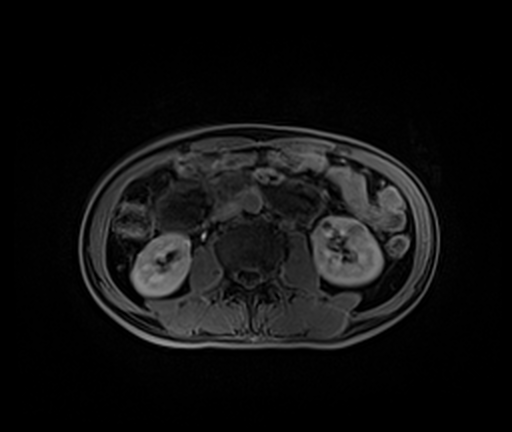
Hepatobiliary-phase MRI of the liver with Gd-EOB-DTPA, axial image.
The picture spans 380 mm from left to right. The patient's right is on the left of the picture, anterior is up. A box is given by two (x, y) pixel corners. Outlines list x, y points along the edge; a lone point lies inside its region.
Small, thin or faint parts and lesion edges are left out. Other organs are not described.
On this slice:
- Right paraspinal muscle group: outline (218, 286) (223, 286) (228, 294) (235, 294) (245, 300) (247, 327) (241, 331) (172, 333) (168, 326) (162, 323) (160, 312) (164, 308) (183, 304) (194, 296) (203, 296)
- Left paraspinal muscle group: outline (296, 292) (311, 292) (335, 302) (342, 310) (347, 310) (349, 321) (343, 331) (338, 333) (337, 337) (266, 337) (254, 331) (258, 304) (275, 304) (284, 296)